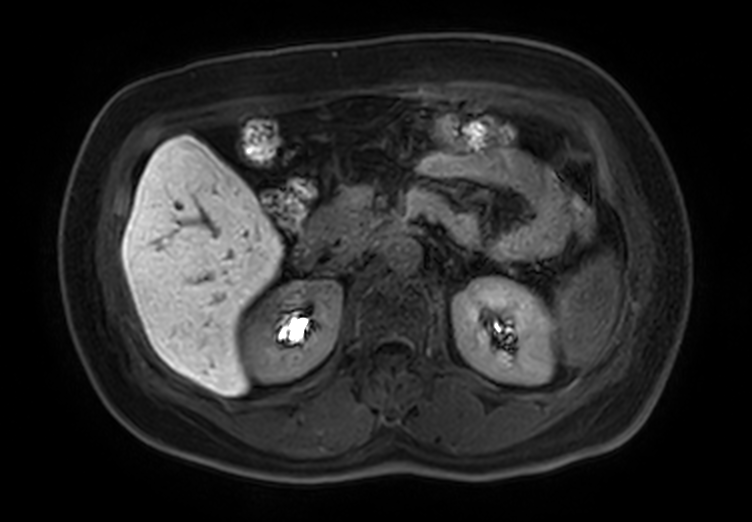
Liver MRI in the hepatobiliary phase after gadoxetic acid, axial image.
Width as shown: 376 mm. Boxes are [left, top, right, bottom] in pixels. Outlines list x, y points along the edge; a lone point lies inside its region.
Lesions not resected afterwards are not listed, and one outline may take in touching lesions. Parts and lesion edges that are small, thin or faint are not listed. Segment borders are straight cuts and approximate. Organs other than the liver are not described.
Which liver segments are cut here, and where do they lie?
Segment V (right anterior section, inferior): outline 180,136 203,144 253,194 281,248 271,277 126,273 122,244 138,184 154,152. Segment VI (right posterior section, inferior) lies at outline 128,274 269,278 243,304 233,328 235,353 245,378 241,393 218,393 180,373 160,357 144,329.
No lesion that was later resected is cut by this slice.